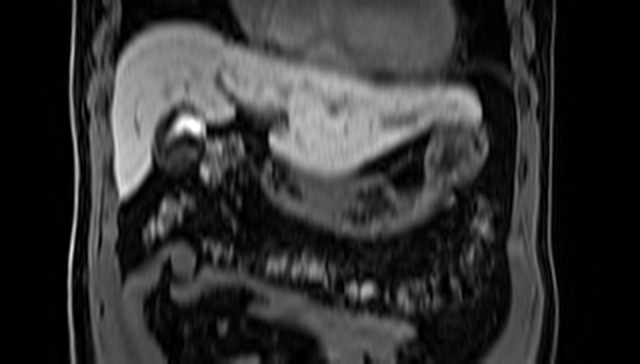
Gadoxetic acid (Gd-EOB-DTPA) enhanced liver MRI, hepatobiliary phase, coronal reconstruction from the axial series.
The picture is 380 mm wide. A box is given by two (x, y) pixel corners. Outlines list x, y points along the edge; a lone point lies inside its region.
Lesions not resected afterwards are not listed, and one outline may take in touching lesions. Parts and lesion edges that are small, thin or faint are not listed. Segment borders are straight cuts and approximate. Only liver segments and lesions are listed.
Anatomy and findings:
- S2: (316, 88)
- S3: (318, 141)
- S4: (201, 71)
- S5: (133, 149)
- S8: (138, 87)
No lesion that was later resected is cut by this slice.